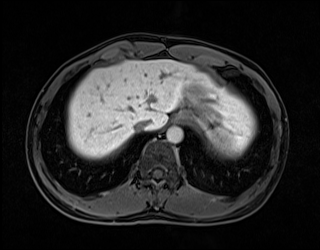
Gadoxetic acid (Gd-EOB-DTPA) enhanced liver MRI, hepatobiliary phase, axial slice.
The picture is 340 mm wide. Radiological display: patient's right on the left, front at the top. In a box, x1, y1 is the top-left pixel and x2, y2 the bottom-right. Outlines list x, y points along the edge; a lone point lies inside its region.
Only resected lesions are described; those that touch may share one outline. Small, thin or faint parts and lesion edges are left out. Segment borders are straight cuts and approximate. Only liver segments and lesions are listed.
Segment I (caudate lobe) is seen at outline 150,109 165,113 167,115 167,120 161,127 156,129 146,129 146,127 149,125 150,122 142,119 142,115 146,110. Segment II (left lateral section, superior) is seen at outline 161,59 193,66 217,87 223,88 247,106 254,129 244,148 237,153 225,150 226,127 221,116 212,112 192,88 186,88 178,103 168,112 151,109 150,61. Segment IV (left medial section) is seen at outline 127,60 149,61 150,64 150,108 146,109 141,116 100,69 100,68 116,65. Segment VII (right posterior section, superior): x1=68 y1=126 x2=133 y2=157. Segment VIII (right anterior section, superior) occupies outline 98,68 140,115 141,120 134,125 68,130 69,104 71,98 81,81 91,71.
This slice passes through no resected lesion.